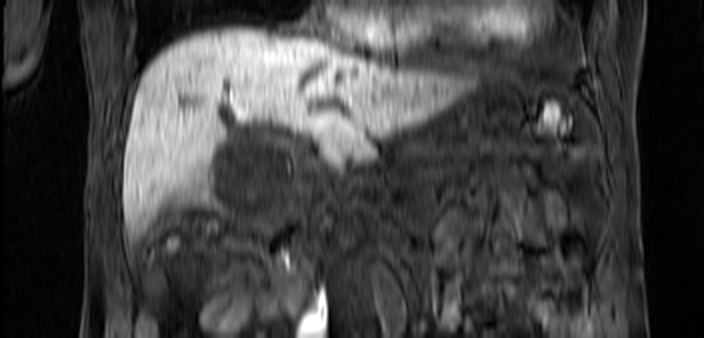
Preoperative liver MRI, hepatobiliary phase (gadoxetate), coronal reconstruction from the axial series.
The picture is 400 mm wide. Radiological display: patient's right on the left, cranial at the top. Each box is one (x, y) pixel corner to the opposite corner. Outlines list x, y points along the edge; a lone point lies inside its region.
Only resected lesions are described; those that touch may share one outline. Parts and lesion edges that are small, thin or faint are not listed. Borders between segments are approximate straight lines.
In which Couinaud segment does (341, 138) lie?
Couinaud segment I.
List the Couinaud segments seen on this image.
Couinaud segments I, II, III, IV, V and VIII.
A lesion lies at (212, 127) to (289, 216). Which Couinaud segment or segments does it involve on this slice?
Couinaud segment V.
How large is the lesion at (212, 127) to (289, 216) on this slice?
About 53 mm.
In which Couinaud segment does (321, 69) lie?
Couinaud segment IV.
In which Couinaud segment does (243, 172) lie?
Couinaud segment V.
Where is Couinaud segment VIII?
Outline 213,26 262,26 277,37 307,43 297,120 292,126 279,126 276,120 251,120 249,125 255,131 130,131 140,80 150,64 173,42 193,32 210,32.
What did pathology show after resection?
Hepatocellular carcinoma.